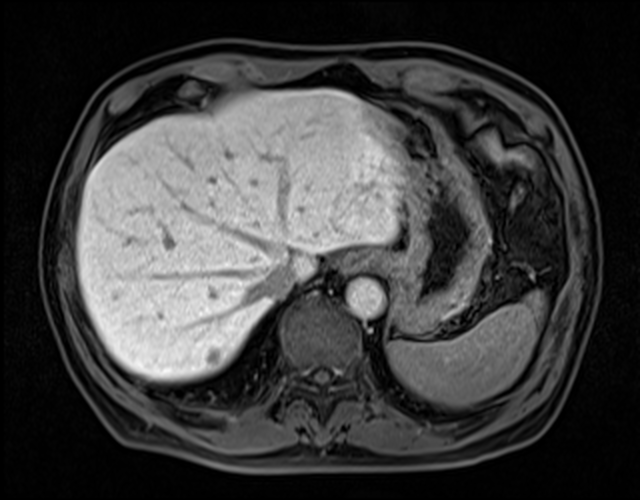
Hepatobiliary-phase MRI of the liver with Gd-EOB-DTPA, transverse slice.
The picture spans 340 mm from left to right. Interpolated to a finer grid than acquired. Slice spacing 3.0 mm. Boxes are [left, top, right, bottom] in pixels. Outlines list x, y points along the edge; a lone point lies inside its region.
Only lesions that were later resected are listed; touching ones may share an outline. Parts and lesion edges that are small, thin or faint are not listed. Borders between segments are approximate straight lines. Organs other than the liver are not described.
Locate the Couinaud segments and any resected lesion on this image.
Segment 1 is seen at outline 290,252 311,252 312,254 317,254 319,256 319,267 317,268 315,275 312,275 305,281 296,281 292,272 289,269 286,269 286,266 292,257. Segment 2 is seen at outline 310,88 337,90 373,106 381,114 381,133 397,158 389,176 389,197 399,226 395,241 383,245 342,245 319,255 288,249 270,96. Segment 4 is seen at outline 244,94 269,96 285,235 291,254 289,261 270,253 110,151 134,130 160,116 207,112 230,96. Segment 7 is seen at outline 136,272 275,273 261,282 257,294 271,300 269,307 251,322 243,343 219,369 187,381 156,381 138,377 118,363 88,311 80,287 80,274. Segment 8 lies at outline 104,152 111,152 183,196 287,265 277,271 78,273 76,224 80,198 88,170. Liver lesion: outline 214,348 221,350 223,357 221,358 221,361 219,363 212,365 211,363 208,363 206,356 208,355 208,352 210,350 213,350, located in segment 7, longest diameter 10 mm here, darker than the surrounding parenchyma.